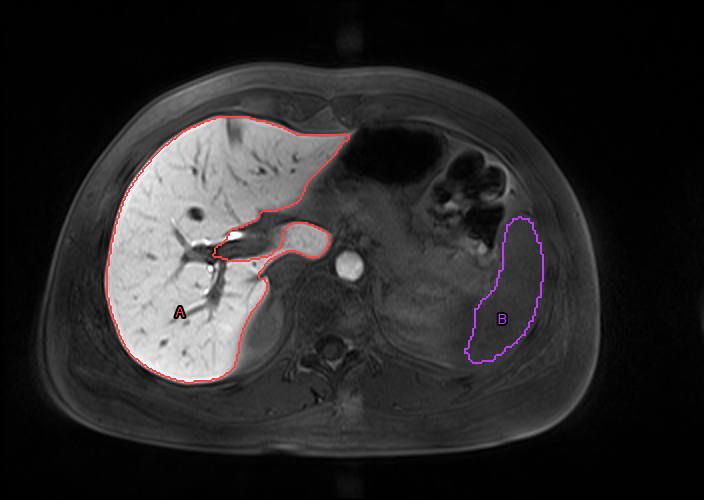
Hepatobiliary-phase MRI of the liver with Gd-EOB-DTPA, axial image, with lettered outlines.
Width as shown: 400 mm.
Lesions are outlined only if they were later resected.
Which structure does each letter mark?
A: liver
B: spleen